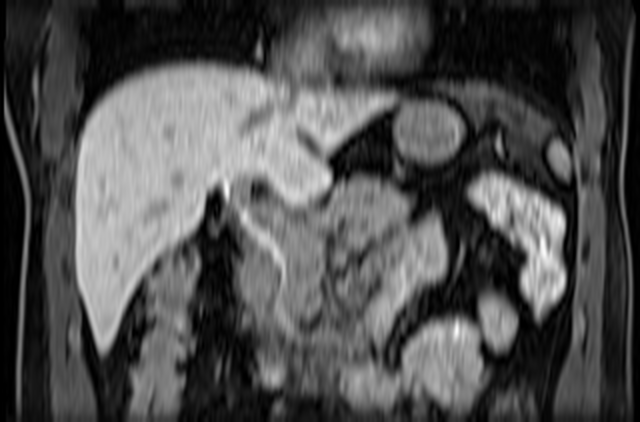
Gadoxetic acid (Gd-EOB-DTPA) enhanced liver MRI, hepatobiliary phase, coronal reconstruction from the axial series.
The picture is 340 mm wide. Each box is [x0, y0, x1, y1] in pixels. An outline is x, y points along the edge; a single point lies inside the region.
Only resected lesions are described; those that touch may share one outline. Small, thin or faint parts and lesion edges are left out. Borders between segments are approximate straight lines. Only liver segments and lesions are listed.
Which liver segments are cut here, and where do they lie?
S1 lies at (293, 170). S2 is seen at (327, 117). S4 lies at (277, 108). S5 is seen at (118, 233). S8 lies at (179, 128).